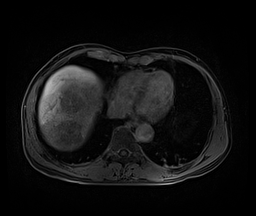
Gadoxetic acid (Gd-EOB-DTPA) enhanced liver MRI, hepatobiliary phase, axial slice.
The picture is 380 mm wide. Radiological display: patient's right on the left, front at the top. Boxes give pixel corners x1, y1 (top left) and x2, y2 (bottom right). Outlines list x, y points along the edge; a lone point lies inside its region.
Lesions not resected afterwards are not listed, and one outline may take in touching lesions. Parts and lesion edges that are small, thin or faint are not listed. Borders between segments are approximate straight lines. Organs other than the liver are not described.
Segment VII is seen at x1=40 y1=103 x2=99 y2=149. Segment VIII is seen at x1=41 y1=66 x2=100 y2=103. The lesion is seen at x1=41 y1=77 x2=98 y2=149, in segment VII with extension into segment VIII, longest diameter 111 mm here, darker than the surrounding parenchyma.